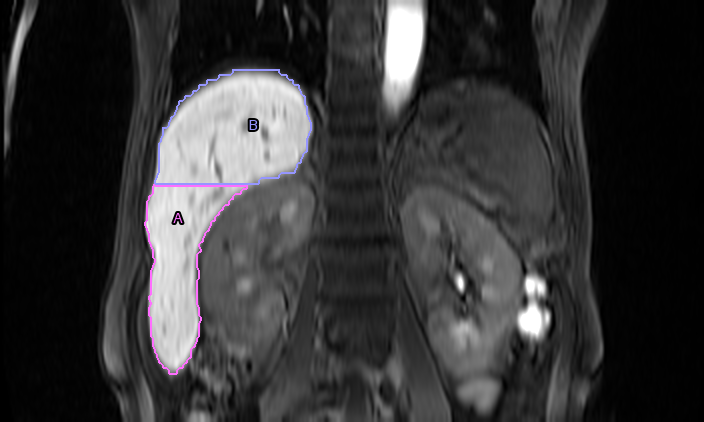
Preoperative liver MRI, hepatobiliary phase (gadoxetate), coronal reconstruction from the axial series, with lettered outlines.
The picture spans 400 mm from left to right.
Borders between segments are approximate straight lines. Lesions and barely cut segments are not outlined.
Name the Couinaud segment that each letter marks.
A: segment VI
B: segment VII